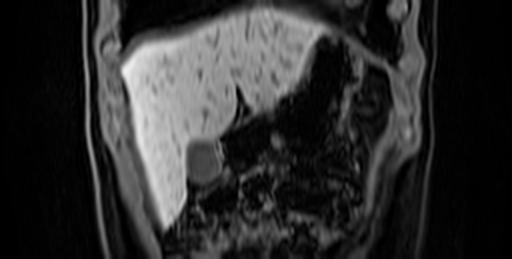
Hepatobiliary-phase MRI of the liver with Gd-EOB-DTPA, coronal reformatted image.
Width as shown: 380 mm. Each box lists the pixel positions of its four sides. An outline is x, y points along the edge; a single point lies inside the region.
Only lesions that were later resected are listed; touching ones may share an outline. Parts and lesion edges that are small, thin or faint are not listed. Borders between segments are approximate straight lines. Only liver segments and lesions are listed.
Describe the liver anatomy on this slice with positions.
S2 is seen at outline (234, 8) (286, 8) (294, 16) (306, 16) (308, 20) (324, 24) (327, 31) (313, 41) (305, 60) (240, 60) (236, 35) (238, 25) (234, 19). S3 occupies outline (240, 61) (305, 61) (305, 63) (299, 74) (299, 79) (282, 96) (277, 98) (271, 108) (261, 108) (259, 112) (254, 112) (246, 104) (244, 94) (238, 84). S4 is seen at outline (233, 8) (239, 53) (235, 112) (223, 132) (212, 137) (210, 141) (188, 141) (178, 91) (182, 87) (188, 67) (188, 33) (199, 24) (207, 24) (209, 20) (217, 20) (219, 16) (231, 16). S5 lies at outline (134, 109) (181, 109) (183, 114) (187, 138) (185, 201) (170, 222) (162, 221) (150, 189) (144, 159) (136, 140). S8 is seen at outline (185, 32) (189, 37) (189, 51) (185, 57) (187, 67) (181, 87) (177, 90) (181, 108) (134, 108) (130, 104) (128, 86) (122, 75) (126, 61) (147, 40) (171, 40) (173, 36) (183, 36).
No lesion that was later resected is cut by this slice.